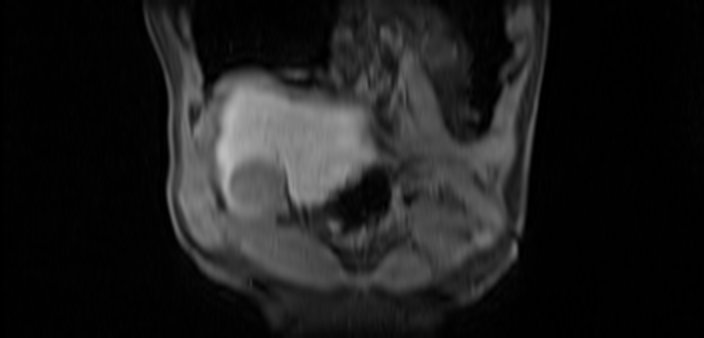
Gd-EOB-DTPA MRI, hepatobiliary phase, before liver resection, coronal reconstruction from the axial series.
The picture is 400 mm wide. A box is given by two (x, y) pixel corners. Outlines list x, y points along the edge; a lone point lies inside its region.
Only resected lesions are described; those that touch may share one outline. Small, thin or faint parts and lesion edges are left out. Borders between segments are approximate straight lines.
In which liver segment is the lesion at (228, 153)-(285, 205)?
Segment IV.
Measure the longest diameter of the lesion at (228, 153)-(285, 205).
About 35 mm.
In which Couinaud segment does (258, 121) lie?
Segment IV (left medial section).
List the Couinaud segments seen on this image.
Segments III and IV.